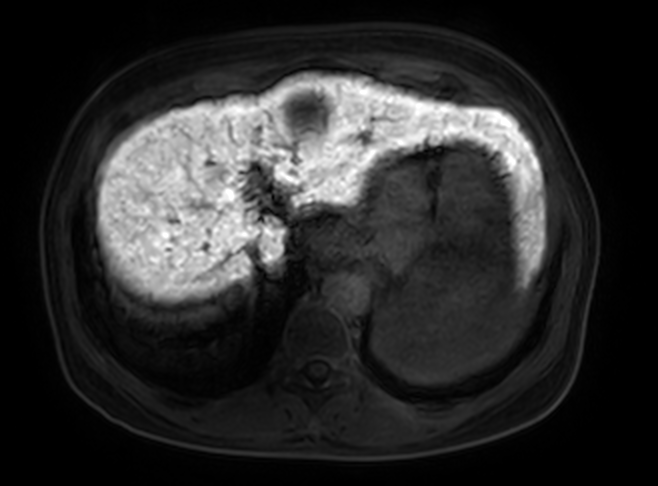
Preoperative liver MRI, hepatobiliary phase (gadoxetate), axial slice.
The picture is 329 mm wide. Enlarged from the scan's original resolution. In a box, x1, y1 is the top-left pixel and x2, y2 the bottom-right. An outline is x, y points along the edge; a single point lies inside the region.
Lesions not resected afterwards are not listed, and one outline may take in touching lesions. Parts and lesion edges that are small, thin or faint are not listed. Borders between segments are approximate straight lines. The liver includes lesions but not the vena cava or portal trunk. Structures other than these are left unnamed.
The liver lies at outline 298,74 371,78 509,114 535,154 543,198 545,249 531,279 518,287 506,172 481,145 436,143 378,155 363,195 341,207 294,205 273,171 246,167 241,191 287,234 275,261 246,245 249,277 199,301 152,303 122,287 100,251 108,150 150,118 257,98. The spleen lies at x1=370 y1=154 x2=519 y2=383. Liver lesion: x1=282 y1=90 x2=329 y2=133, located in segment II, measuring 24 mm on this slice, darker than the surrounding parenchyma.